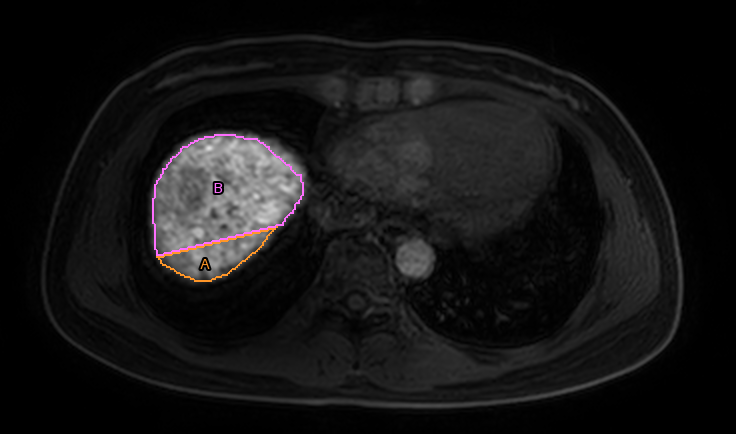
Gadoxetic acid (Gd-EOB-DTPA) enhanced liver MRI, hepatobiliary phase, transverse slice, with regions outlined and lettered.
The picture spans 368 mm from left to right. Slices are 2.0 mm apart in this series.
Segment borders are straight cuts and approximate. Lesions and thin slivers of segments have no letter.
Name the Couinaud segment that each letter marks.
A: segment 7
B: segment 8